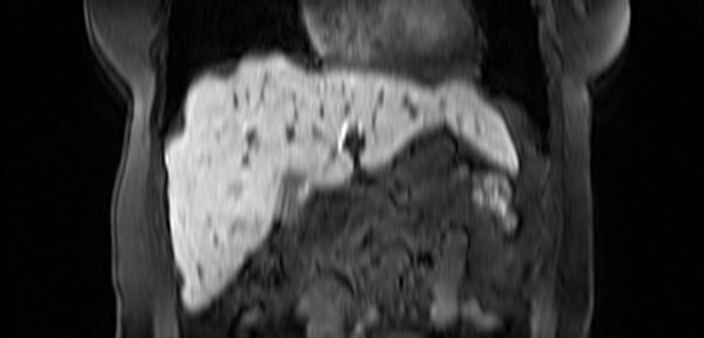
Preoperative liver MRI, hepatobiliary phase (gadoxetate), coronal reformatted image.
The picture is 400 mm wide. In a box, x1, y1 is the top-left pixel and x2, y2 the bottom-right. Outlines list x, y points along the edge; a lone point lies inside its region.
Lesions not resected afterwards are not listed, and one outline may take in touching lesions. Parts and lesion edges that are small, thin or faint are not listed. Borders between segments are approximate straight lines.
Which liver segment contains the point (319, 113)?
S4.
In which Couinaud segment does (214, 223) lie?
S5.
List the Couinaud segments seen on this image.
S2, S3, S4, S5 and S8.
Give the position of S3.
Outline 364,143 405,143 405,151 397,152 382,168 361,168 360,154 and outline 474,143 513,143 519,165 517,172 509,173 506,168 499,168 496,163 491,163 484,152 478,151.
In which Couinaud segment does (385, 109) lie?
S2.